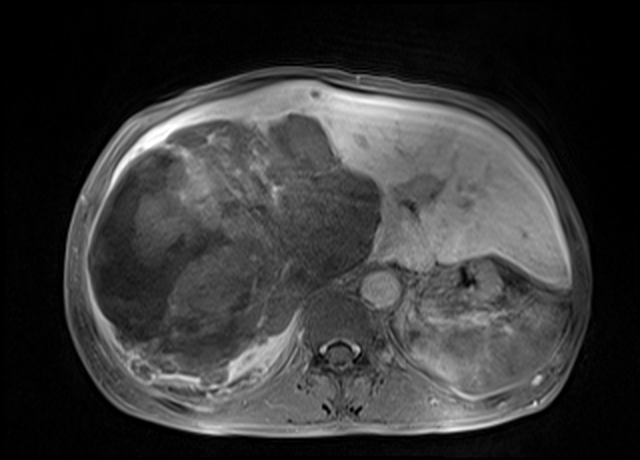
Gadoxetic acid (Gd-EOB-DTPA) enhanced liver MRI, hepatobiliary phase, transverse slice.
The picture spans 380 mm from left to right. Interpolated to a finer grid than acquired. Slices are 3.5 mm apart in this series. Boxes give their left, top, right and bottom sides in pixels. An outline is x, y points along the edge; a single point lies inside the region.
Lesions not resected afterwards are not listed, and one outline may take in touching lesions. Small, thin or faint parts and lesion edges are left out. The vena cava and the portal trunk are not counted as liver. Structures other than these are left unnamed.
{"liver": "outline (290, 80) (455, 106) (489, 120) (529, 154) (545, 182) (561, 218) (569, 281) (554, 283) (501, 253) (484, 253) (469, 263) (432, 259) (425, 269) (380, 259) (318, 291) (295, 312) (287, 335) (273, 351) (223, 385) (174, 385) (126, 371) (100, 337) (84, 297) (84, 232) (116, 170) (150, 132) (206, 104)", "spleen": "outline (532, 298) (567, 306) (567, 321) (561, 337) (545, 363) (531, 375) (491, 395) (464, 395) (460, 391) (460, 364) (455, 357) (442, 351) (442, 334) (452, 326) (491, 326) (498, 320) (515, 316)", "liver lesion": "outline (290, 112) (317, 118) (341, 163) (381, 188) (371, 253) (308, 299) (281, 335) (232, 359) (223, 385) (158, 373) (120, 347) (96, 309) (88, 244) (100, 204) (120, 168) (170, 130) (239, 118) (265, 134); measuring 183 mm on this slice; darker than the surrounding parenchyma"}